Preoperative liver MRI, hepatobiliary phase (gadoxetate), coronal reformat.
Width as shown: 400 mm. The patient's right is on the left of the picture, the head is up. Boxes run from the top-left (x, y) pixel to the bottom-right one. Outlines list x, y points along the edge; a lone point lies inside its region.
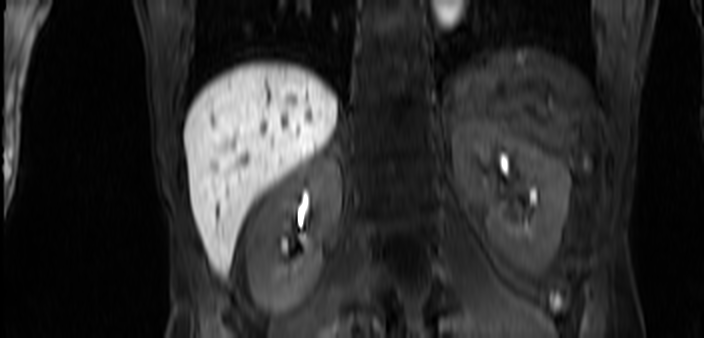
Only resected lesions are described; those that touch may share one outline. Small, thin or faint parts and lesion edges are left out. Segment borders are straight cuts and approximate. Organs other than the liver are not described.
Anatomy and findings:
- Segment VI: outline 186,127 331,127 322,147 317,147 311,157 303,157 274,184 269,184 247,207 233,239 228,274 219,274 212,260 206,257 210,249 202,236 200,217 196,215 190,194 184,141
- Segment VII: outline 241,63 296,63 299,69 314,74 335,96 335,125 186,126 194,101 206,85 212,85 221,74 238,69
This slice passes through no resected lesion.